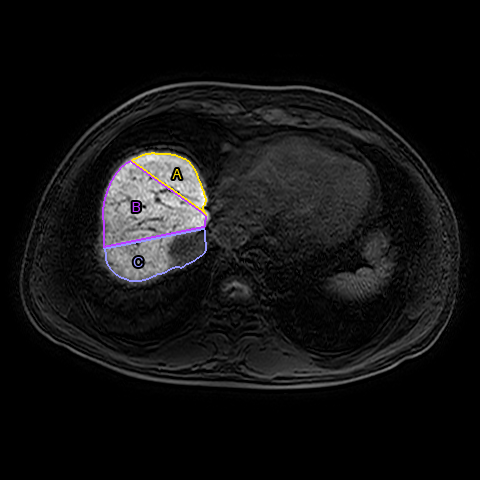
Hepatobiliary-phase MRI of the liver with Gd-EOB-DTPA, axial slice, with lettered outlines.
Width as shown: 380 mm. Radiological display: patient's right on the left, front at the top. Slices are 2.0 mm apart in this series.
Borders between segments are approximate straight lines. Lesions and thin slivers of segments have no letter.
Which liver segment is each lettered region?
A: segment 4
B: segment 8
C: segment 7